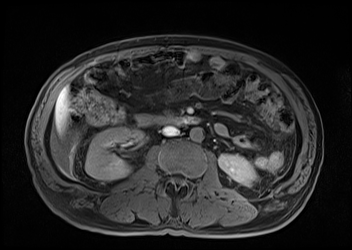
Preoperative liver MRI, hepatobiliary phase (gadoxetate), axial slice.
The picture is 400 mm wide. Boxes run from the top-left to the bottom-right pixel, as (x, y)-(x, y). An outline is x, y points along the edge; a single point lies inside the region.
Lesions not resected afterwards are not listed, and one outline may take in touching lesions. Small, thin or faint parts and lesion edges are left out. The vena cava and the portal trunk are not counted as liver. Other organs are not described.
The liver is seen at (56, 90)-(67, 128). The right paraspinal muscle group (erector spinae) occupies (100, 189)-(168, 223). Left paraspinal muscle group (erector spinae): (177, 198)-(254, 227).